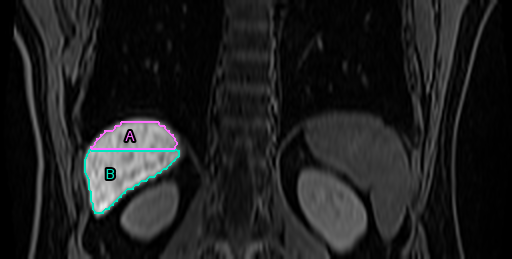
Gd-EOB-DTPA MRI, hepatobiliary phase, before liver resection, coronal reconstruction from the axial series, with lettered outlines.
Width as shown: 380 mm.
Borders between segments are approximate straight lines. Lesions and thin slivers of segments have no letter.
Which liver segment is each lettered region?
A: Couinaud segment VII
B: Couinaud segment VI